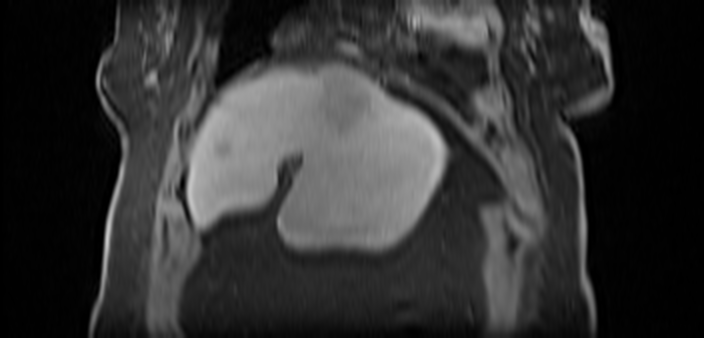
Hepatobiliary-phase MRI of the liver with Gd-EOB-DTPA, coronal reformat.
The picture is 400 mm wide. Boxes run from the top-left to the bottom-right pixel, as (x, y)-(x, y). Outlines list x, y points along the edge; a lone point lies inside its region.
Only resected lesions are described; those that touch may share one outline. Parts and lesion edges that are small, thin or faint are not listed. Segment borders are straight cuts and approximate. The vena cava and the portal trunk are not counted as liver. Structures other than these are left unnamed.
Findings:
- Liver: outline (281, 63) (297, 69) (342, 63) (439, 128) (447, 149) (443, 178) (394, 247) (368, 252) (360, 242) (295, 247) (284, 241) (278, 217) (304, 167) (300, 152) (285, 154) (270, 200) (242, 210) (227, 205) (208, 231) (194, 225) (188, 180) (198, 128) (226, 85)
- Liver lesion: outline (325, 69) (352, 69) (373, 85) (375, 98) (358, 131) (327, 136) (320, 130) (316, 120) (316, 96) (320, 75); lying in S2; measuring 41 mm on this slice